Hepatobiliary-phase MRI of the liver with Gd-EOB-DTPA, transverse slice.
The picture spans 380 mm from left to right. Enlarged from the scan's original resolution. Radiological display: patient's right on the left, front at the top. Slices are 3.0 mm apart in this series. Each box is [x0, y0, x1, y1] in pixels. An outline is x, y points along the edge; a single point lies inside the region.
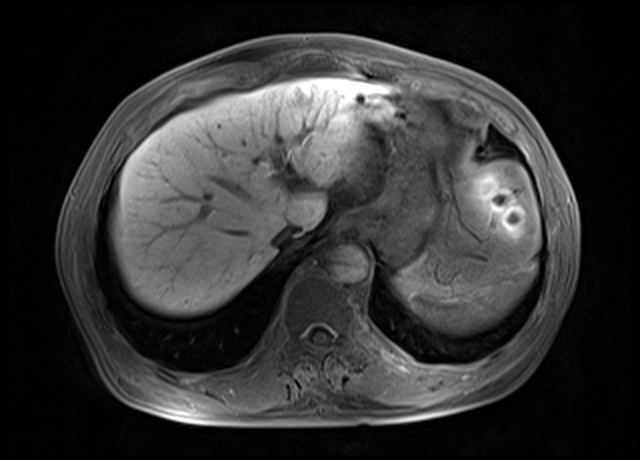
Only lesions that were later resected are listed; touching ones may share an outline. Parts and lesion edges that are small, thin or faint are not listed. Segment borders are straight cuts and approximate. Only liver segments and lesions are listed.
S1 is seen at outline 310,190 323,192 325,196 325,213 315,227 302,229 299,225 294,225 284,219 282,215 282,198 286,194 309,192. S2: outline 318,78 356,84 389,82 389,91 376,91 375,95 395,108 395,117 389,123 374,123 367,117 361,120 351,167 325,185 300,173 286,157 268,89. S4 is seen at outline 266,86 285,150 285,155 273,158 273,175 287,192 281,198 281,213 260,203 160,131 172,118 201,108 216,98 247,94. S7: outline 218,232 275,234 271,238 275,253 243,287 225,301 203,311 164,311 148,305 132,293 118,261 114,234 195,236. S8: outline 158,130 260,204 281,214 285,225 277,233 114,233 122,170 140,144.